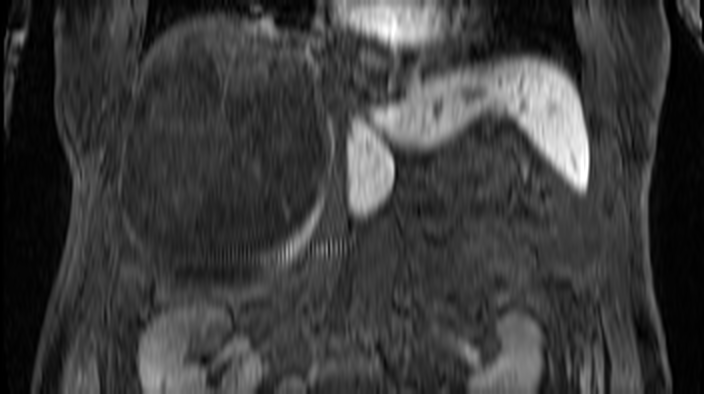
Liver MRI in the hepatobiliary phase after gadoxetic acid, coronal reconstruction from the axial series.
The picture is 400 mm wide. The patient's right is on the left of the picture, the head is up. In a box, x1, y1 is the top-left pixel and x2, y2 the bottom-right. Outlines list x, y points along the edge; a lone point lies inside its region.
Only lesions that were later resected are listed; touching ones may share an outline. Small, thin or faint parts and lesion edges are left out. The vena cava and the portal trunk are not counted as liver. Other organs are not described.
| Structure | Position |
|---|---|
| liver | box x1=116 y1=12 x2=339 y2=301 and outline 507,55 546,55 577,87 589,143 585,195 577,196 550,170 514,116 487,110 440,147 407,153 386,141 393,189 372,214 351,214 346,204 352,118 364,117 368,123 372,106 390,105 399,92 414,92 437,74 494,68 |
| lesion | x1=118 y1=31 x2=333 y2=301; longest diameter 165 mm here |